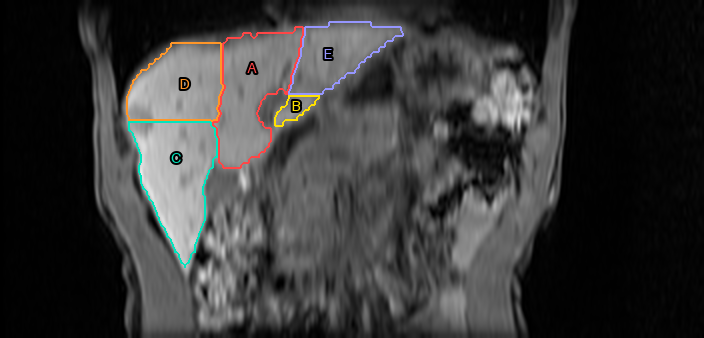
Gd-EOB-DTPA MRI, hepatobiliary phase, before liver resection, coronal reconstruction from the axial series, with lettered outlines.
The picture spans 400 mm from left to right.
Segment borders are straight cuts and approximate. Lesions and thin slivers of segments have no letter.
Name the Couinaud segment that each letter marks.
A: segment 4
B: segment 3
C: segment 5
D: segment 8
E: segment 2